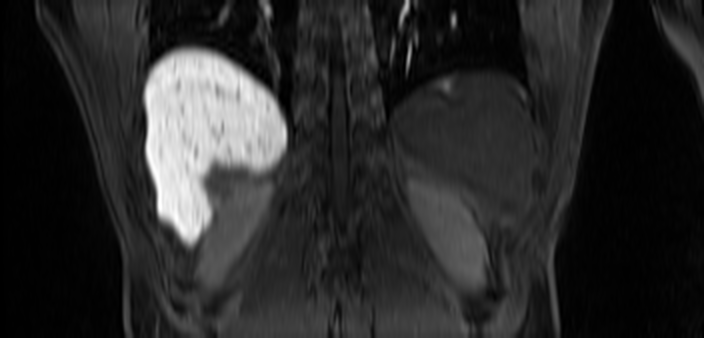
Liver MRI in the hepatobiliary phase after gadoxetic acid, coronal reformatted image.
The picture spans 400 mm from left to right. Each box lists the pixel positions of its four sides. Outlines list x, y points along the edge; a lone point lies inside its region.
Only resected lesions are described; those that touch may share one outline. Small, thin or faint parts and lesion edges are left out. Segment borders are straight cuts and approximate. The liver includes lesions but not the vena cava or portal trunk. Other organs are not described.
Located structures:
- Liver: left=144, top=42, right=287, bottom=242
- Spleen: left=402, top=74, right=531, bottom=200
- Hepatic lesion: left=202, top=158, right=253, bottom=194; measuring 31 mm on this slice; darker than the surrounding parenchyma